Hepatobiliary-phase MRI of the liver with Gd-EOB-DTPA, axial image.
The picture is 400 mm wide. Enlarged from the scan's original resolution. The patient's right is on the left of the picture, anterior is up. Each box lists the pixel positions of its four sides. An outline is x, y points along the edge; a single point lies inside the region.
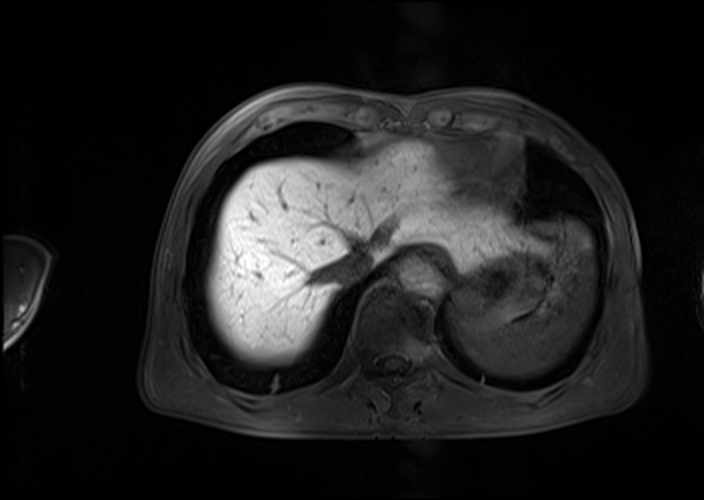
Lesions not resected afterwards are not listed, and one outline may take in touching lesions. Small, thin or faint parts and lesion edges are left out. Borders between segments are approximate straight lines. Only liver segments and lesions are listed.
Segment 1 is seen at outline (374, 244) (391, 244) (393, 251) (375, 267) (372, 267) (372, 256) (368, 255) (368, 248). Segment 2 occupies outline (440, 172) (449, 180) (451, 193) (458, 200) (470, 206) (495, 210) (518, 232) (545, 242) (549, 251) (528, 253) (516, 247) (462, 271) (450, 252) (439, 243) (416, 241) (392, 245) (386, 237) (386, 228). Segment 4 is seen at outline (408, 142) (427, 146) (441, 171) (397, 214) (385, 228) (385, 233) (374, 233) (369, 239) (350, 239) (264, 165) (280, 160) (317, 160) (355, 166). Segment 7 occupies outline (314, 280) (331, 284) (333, 291) (309, 341) (287, 359) (258, 361) (246, 357) (226, 339) (216, 323) (214, 312) (218, 310). Segment 8 lies at outline (258, 166) (269, 168) (345, 234) (349, 238) (347, 251) (339, 259) (320, 267) (311, 276) (313, 281) (214, 311) (210, 276) (218, 249) (222, 212) (234, 188).
No resected lesion lies on this slice.